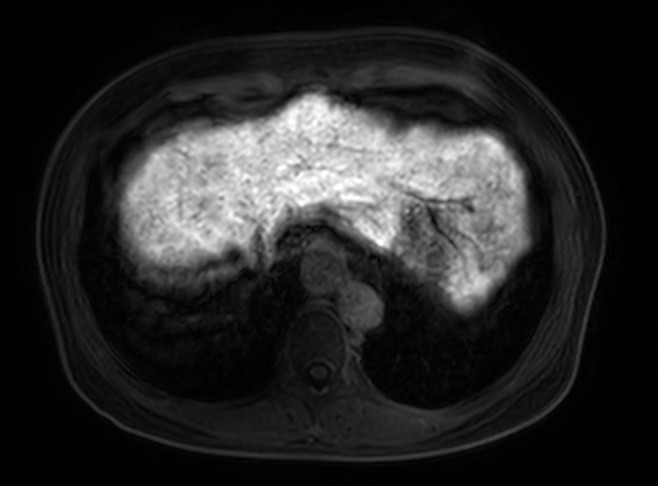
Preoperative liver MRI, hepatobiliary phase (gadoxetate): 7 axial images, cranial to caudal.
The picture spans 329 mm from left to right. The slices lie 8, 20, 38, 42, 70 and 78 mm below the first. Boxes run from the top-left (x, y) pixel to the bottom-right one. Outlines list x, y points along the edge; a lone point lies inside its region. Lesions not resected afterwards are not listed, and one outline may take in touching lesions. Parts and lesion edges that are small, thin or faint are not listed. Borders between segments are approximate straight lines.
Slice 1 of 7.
Shows segments II, IV, VII and VIII.
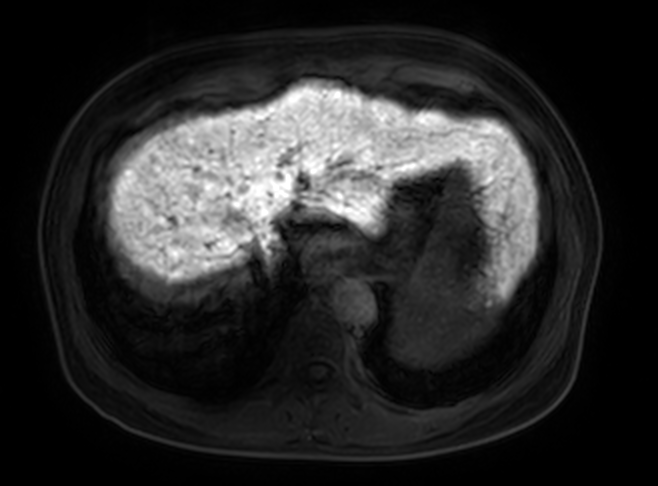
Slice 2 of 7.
Shows segments I, II, IV, VII and VIII.
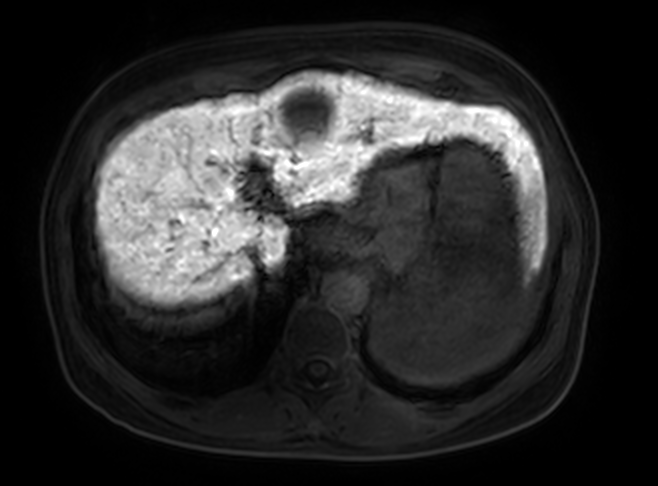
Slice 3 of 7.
Shows segments I, II, IV, VII and VIII. Lesion at (278, 88) to (333, 137), lying in segment II, 28 mm across on this slice, hypointense relative to the liver.
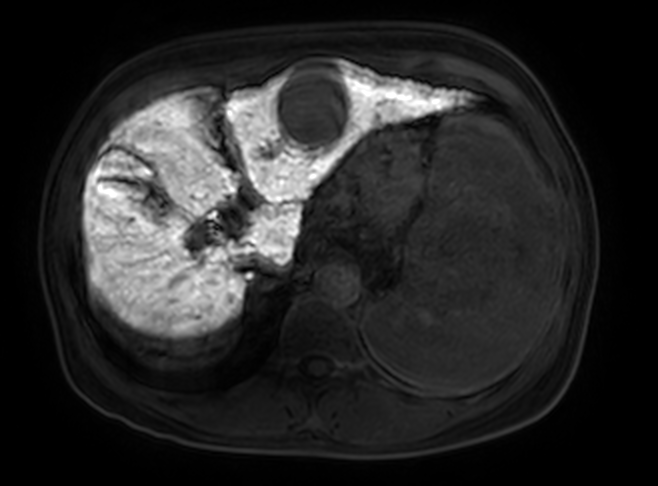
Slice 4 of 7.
Shows segments I, III, IV, V and VI. Lesion at (278, 60) to (347, 149), in segment III, 46 mm across on this slice, hypointense to the surrounding liver.
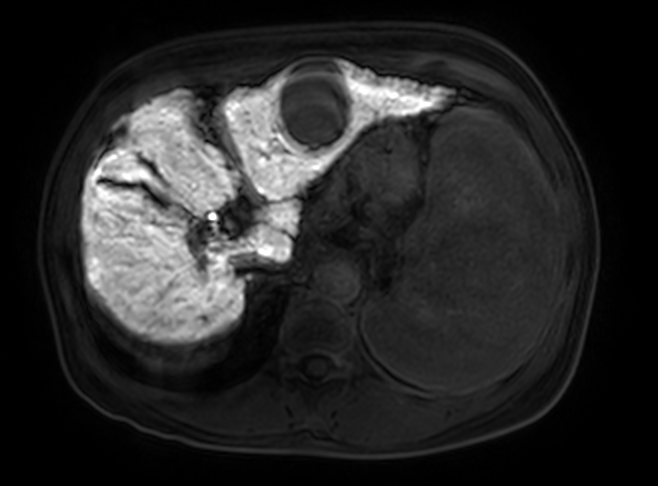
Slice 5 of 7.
Shows segments I, III, IV, V and VI. Lesion at (282, 60) to (349, 149), lying in segment III, measuring 46 mm on this slice, hypointense relative to the liver.
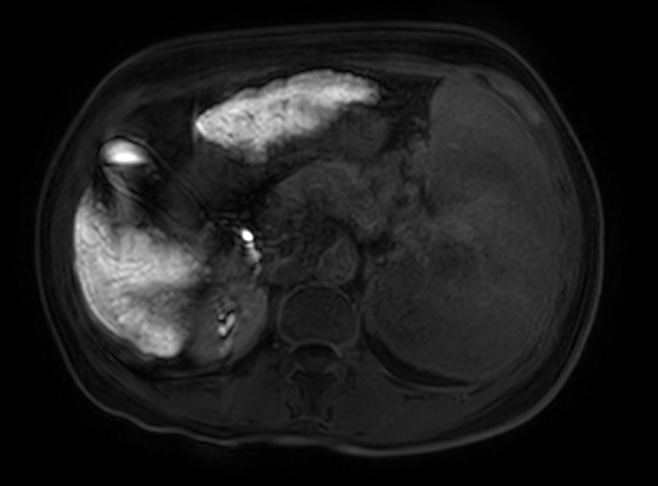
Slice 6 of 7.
Shows segments III, V and VI.
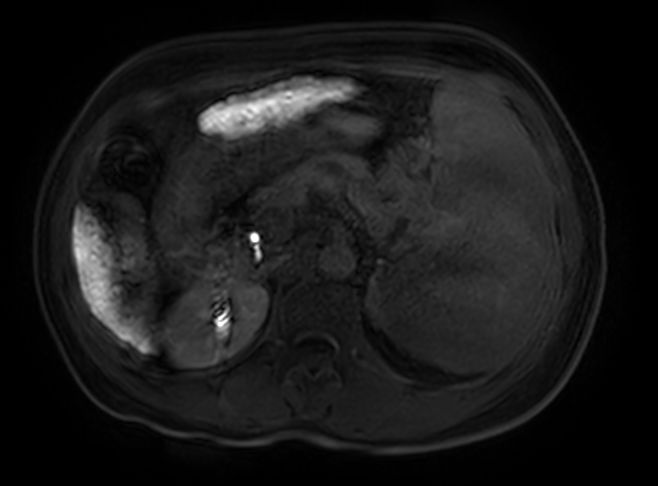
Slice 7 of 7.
Shows segments III, V and VI.
Impression: lesion in segment III, extending into segment II, up to 46 mm across; later resected. Histology of the resected specimen: hepatocellular carcinoma. Non-tumoral liver on pathology: fibrosis or cirrhosis.